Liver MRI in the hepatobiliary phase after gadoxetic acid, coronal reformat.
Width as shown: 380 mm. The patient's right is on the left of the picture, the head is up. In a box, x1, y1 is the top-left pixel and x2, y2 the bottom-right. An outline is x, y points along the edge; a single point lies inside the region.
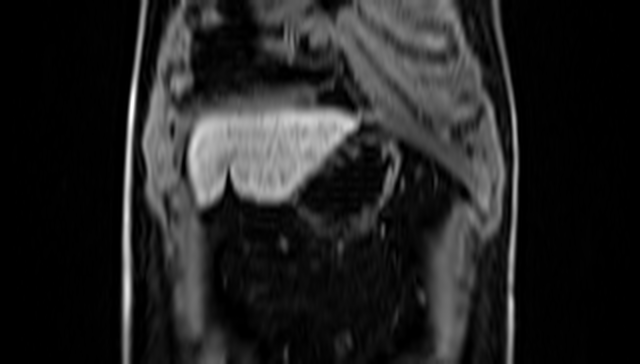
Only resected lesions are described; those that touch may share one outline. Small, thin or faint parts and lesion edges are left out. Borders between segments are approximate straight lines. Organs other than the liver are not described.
Located structures:
- Couinaud segment II: x1=248 y1=106 x2=353 y2=146
- Couinaud segment III: x1=230 y1=146 x2=331 y2=201
- Couinaud segment IV: outline 217,111 266,111 267,114 253,140 231,158 223,190 214,201 199,201 188,165 190,142 202,117 214,116